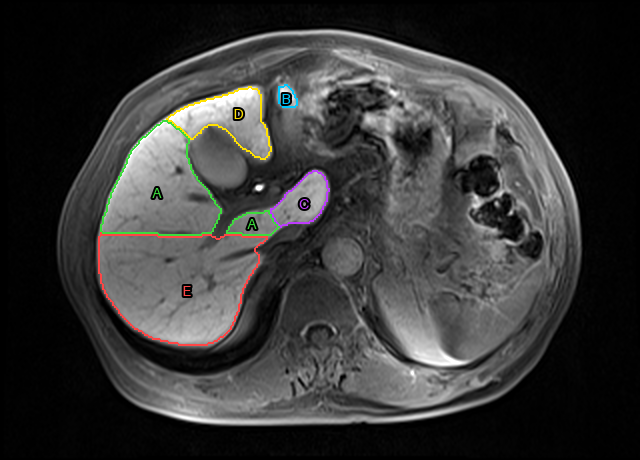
Gadoxetic acid (Gd-EOB-DTPA) enhanced liver MRI, hepatobiliary phase, axial slice, with lettered outlines.
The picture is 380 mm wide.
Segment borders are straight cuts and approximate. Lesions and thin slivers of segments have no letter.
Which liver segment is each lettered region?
A: segment 5
B: segment 3
C: segment 1
D: segment 4
E: segment 6